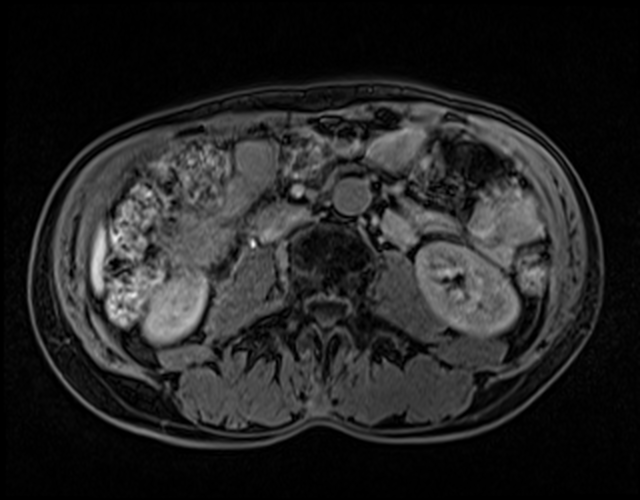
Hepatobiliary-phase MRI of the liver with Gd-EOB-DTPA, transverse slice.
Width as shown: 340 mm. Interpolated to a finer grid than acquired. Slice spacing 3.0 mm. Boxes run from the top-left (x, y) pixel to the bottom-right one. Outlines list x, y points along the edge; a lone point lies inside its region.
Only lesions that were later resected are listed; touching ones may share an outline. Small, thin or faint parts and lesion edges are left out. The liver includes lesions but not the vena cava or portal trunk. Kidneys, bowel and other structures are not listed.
On this slice:
- Liver: (90, 226) to (105, 295)
- Right paraspinal muscle group (erector spinae): (178, 346) to (313, 427)
- Left paraspinal muscle group (erector spinae): (328, 350) to (473, 421)
No lesion that was later resected is cut by this slice.